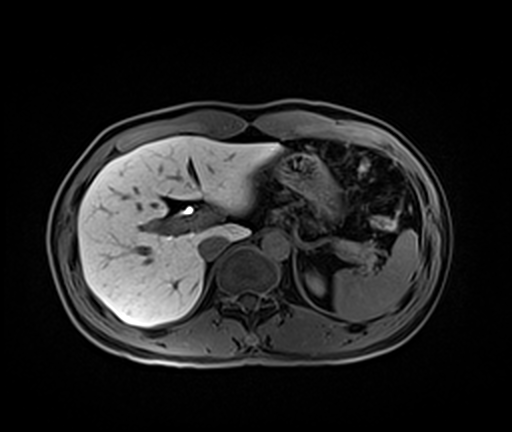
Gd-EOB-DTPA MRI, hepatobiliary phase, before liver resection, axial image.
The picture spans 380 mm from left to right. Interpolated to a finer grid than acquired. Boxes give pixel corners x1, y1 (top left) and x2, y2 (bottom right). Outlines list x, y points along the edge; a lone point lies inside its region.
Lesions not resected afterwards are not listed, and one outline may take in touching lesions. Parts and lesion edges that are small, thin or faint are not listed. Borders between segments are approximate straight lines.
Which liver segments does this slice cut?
Couinaud segments I, III, IV, V and VI.
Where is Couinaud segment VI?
Outline 90,250 197,252 203,260 201,293 193,305 177,319 153,325 128,323 116,315 116,312 88,285 80,252.
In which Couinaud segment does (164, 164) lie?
Couinaud segment IV.
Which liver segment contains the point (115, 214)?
Couinaud segment V.